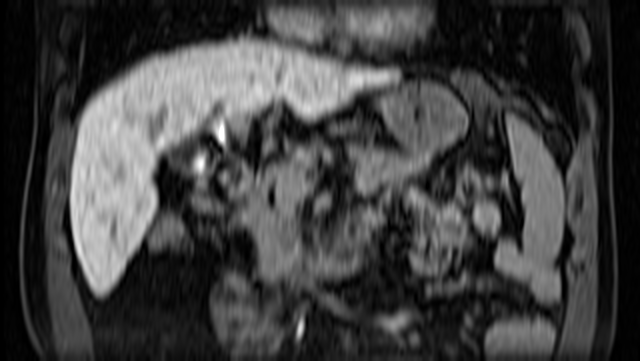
Liver MRI in the hepatobiliary phase after gadoxetic acid, coronal reformat.
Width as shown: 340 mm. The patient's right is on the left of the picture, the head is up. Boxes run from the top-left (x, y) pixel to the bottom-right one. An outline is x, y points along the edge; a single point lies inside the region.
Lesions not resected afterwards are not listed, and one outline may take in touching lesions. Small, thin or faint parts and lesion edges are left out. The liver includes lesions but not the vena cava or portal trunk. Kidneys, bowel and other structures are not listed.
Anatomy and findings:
- Liver: outline 239,39 282,55 296,51 350,62 353,68 394,68 397,77 392,84 365,84 317,117 300,117 287,101 272,101 260,112 219,117 183,134 155,159 151,179 157,201 141,241 113,286 95,292 78,258 70,212 72,165 88,102 147,56 181,45 236,45
- Spleen: outline 511,118 520,118 525,128 537,136 551,159 553,173 561,187 561,235 552,264 543,264 534,253 526,252 528,210 522,201 526,187 518,179 518,165 514,162